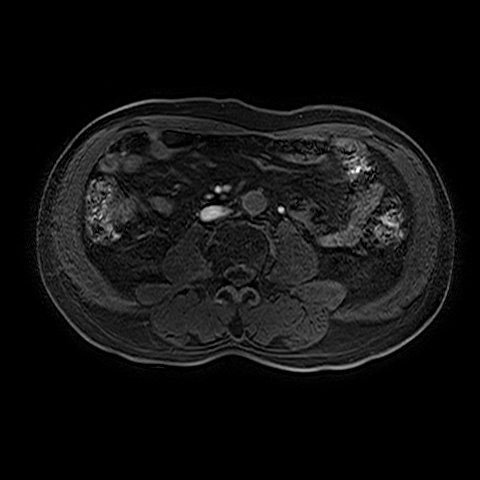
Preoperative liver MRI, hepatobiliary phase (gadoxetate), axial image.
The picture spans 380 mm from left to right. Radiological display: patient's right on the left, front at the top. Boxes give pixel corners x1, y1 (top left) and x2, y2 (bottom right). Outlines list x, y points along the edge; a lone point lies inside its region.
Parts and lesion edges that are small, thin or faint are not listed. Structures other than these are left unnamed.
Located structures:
- Right back muscle group (paraspinal): outline 190,290 198,296 213,296 228,300 233,305 232,320 228,329 217,339 202,342 195,335 182,344 164,337 154,328 153,313 156,305 163,300 173,300 175,296 184,295
- Left back muscle group (paraspinal): outline 275,294 288,295 299,302 314,304 324,309 327,314 327,330 312,343 298,348 280,347 276,339 267,344 255,340 249,324 241,320 241,306 244,303 259,306 265,299